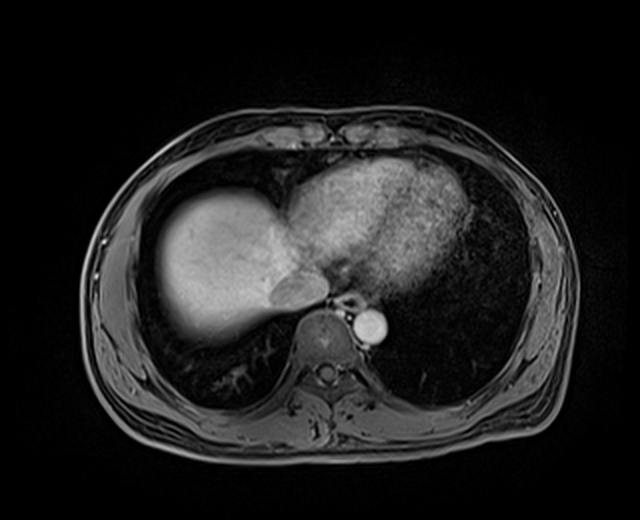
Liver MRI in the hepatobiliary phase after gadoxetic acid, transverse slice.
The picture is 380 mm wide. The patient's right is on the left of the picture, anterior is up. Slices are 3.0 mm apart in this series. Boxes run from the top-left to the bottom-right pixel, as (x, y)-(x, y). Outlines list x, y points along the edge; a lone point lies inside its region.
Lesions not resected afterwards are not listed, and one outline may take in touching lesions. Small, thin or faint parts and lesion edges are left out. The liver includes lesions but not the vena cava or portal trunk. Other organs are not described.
{"liver": "outline (218, 190) (245, 190) (267, 200) (297, 248) (297, 265) (271, 288) (267, 313) (227, 333) (204, 335) (186, 329) (178, 321) (162, 291) (160, 246) (170, 220) (182, 206)"}
No resected lesion lies on this slice.